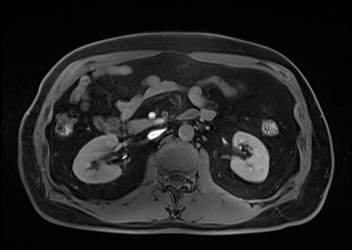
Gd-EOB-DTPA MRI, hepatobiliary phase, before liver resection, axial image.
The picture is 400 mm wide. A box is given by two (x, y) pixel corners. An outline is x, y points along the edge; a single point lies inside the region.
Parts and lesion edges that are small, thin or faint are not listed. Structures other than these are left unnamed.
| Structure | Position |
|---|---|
| right paraspinal muscle group (erector spinae) | (97, 189)-(170, 219) |
| left paraspinal muscle group (erector spinae) | (179, 191)-(253, 221) |